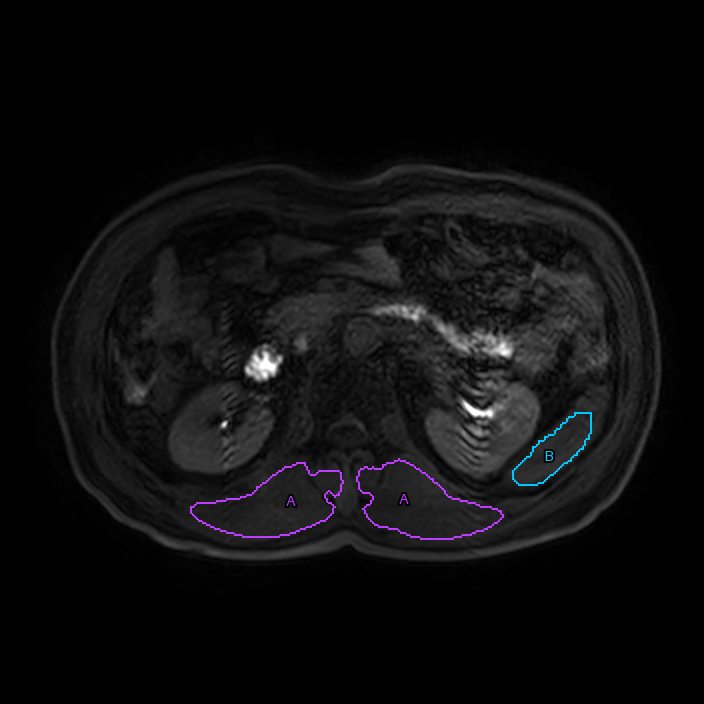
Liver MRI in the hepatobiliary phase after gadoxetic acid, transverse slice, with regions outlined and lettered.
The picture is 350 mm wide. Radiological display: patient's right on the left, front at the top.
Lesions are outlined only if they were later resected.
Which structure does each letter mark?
A: back muscle group (paraspinal)
B: spleen